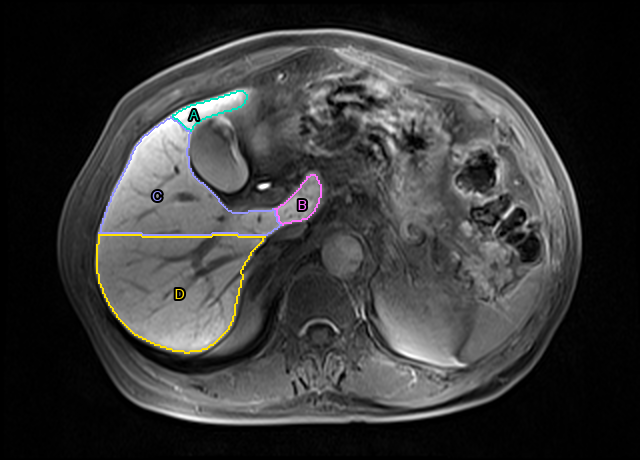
Preoperative liver MRI, hepatobiliary phase (gadoxetate), axial image, with lettered outlines.
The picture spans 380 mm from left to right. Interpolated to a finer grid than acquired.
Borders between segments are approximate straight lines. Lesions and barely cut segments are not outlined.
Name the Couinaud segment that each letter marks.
A: Couinaud segment IV
B: Couinaud segment I
C: Couinaud segment V
D: Couinaud segment VI